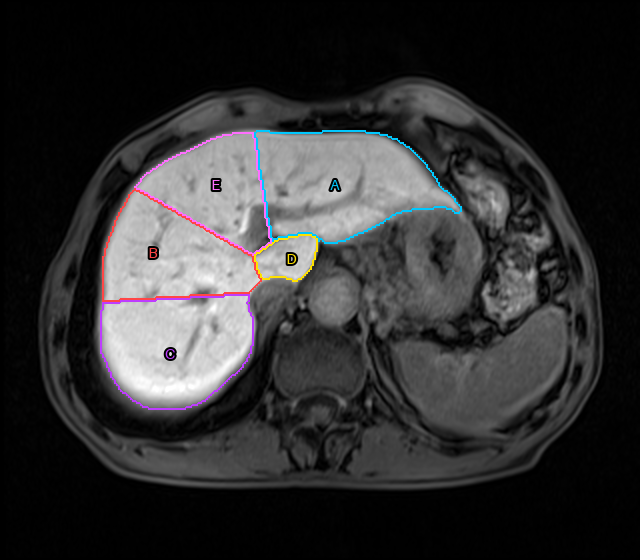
Liver MRI in the hepatobiliary phase after gadoxetic acid, transverse slice, with lettered outlines.
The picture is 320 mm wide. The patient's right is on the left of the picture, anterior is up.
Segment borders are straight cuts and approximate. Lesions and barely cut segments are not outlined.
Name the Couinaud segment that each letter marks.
A: segment III
B: segment VIII
C: segment VII
D: segment I
E: segment IV